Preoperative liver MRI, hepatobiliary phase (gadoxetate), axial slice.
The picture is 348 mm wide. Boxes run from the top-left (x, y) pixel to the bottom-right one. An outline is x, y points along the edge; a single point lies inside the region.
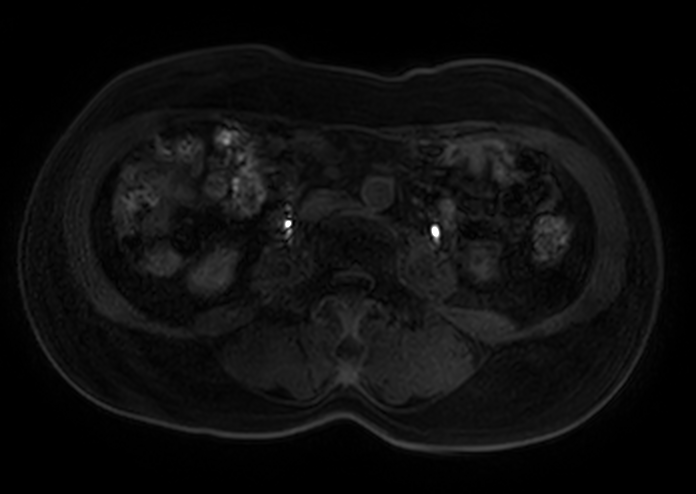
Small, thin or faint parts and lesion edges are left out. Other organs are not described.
The right paraspinal muscle group (erector spinae) lies at outline 318,318 335,322 337,335 333,345 325,346 331,373 307,399 296,397 281,383 256,387 228,371 224,359 228,336 250,324 313,324. The left paraspinal muscle group (erector spinae) is seen at outline 428,312 437,314 465,338 471,348 471,367 455,385 441,393 388,403 364,373 370,357 364,322 381,318 388,324 421,328 422,318.